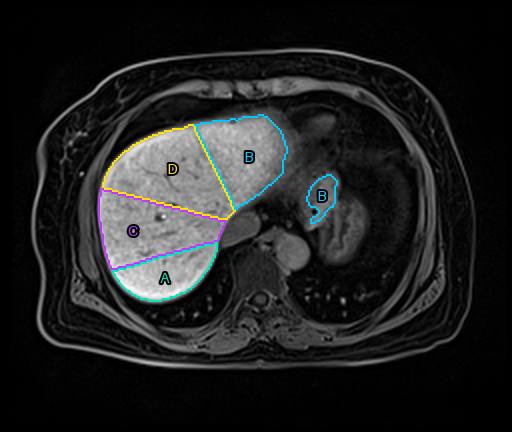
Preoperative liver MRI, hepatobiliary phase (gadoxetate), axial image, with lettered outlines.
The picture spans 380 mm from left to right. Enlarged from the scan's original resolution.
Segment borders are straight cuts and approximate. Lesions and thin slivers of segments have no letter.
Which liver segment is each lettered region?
A: segment VII (right posterior section, superior)
B: segment II (left lateral section, superior)
C: segment VIII (right anterior section, superior)
D: segment IV (left medial section)